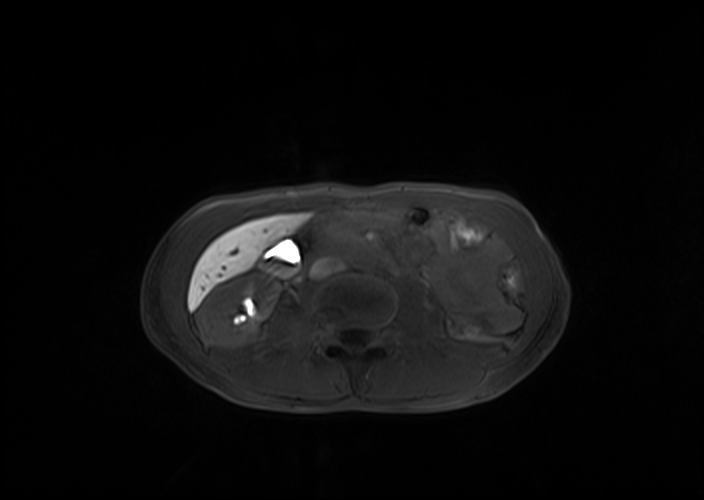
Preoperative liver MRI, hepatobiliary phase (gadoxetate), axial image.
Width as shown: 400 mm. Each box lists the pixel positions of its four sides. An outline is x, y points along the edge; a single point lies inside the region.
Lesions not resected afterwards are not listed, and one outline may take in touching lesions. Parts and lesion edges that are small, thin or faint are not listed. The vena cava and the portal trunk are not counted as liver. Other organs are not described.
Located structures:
- Liver: outline (276, 214) (309, 214) (311, 219) (286, 233) (277, 245) (257, 260) (253, 269) (210, 289) (190, 313) (186, 298) (192, 268) (206, 250) (232, 228) (273, 218)
- Right paraspinal musculature: (321, 379)
- Left paraspinal musculature: (427, 375)
This slice passes through no resected lesion.